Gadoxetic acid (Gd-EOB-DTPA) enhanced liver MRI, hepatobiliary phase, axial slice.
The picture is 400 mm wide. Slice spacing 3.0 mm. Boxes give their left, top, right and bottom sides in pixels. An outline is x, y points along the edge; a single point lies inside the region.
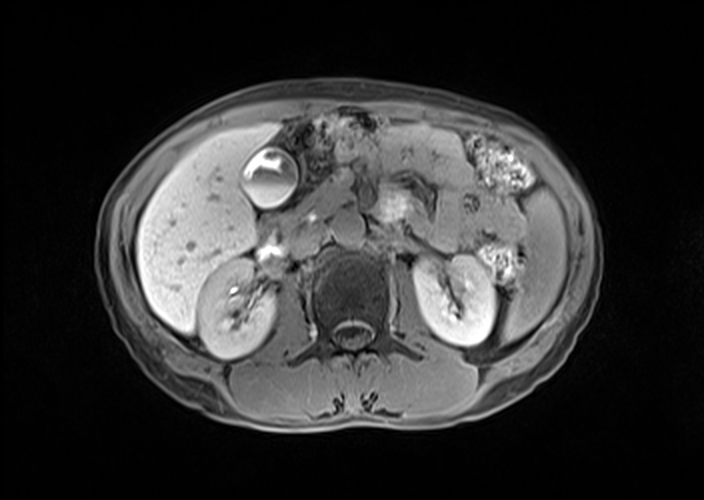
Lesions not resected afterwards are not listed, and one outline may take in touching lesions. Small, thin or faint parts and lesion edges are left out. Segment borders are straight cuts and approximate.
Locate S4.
Outline (274, 124) (281, 124) (281, 127) (273, 134) (273, 137) (270, 137) (267, 141) (260, 143) (259, 147) (255, 148) (255, 151) (252, 151) (252, 148) (248, 145) (248, 142) (240, 133) (240, 130) (267, 128) (268, 126) (273, 126).
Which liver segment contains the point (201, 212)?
S5.
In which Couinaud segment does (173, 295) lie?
S6.
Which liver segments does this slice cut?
S4, S5 and S6.
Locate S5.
Outline (230, 130) (239, 130) (251, 148) (239, 168) (239, 183) (247, 203) (255, 212) (259, 239) (253, 247) (243, 251) (140, 277) (138, 230) (148, 202) (162, 187) (168, 172) (186, 154).